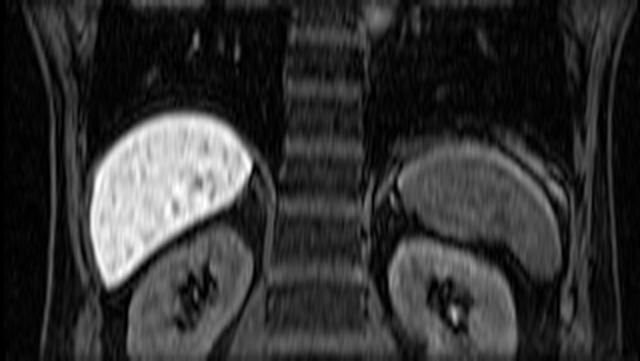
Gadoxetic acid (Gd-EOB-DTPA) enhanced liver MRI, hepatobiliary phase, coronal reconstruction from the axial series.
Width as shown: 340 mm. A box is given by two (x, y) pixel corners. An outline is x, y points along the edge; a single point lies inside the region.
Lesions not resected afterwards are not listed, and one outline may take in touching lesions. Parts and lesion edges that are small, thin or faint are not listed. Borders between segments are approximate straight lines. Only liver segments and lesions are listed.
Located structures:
- Segment VI: outline (103, 158) (252, 158) (253, 173) (230, 208) (213, 213) (210, 219) (199, 219) (147, 258) (140, 270) (119, 281) (116, 292) (109, 292) (90, 235) (92, 181)
- Segment VII: outline (171, 107) (188, 107) (191, 113) (224, 118) (243, 141) (251, 142) (251, 157) (104, 157) (124, 131) (138, 124) (141, 118) (159, 118)
No resected lesion lies on this slice.